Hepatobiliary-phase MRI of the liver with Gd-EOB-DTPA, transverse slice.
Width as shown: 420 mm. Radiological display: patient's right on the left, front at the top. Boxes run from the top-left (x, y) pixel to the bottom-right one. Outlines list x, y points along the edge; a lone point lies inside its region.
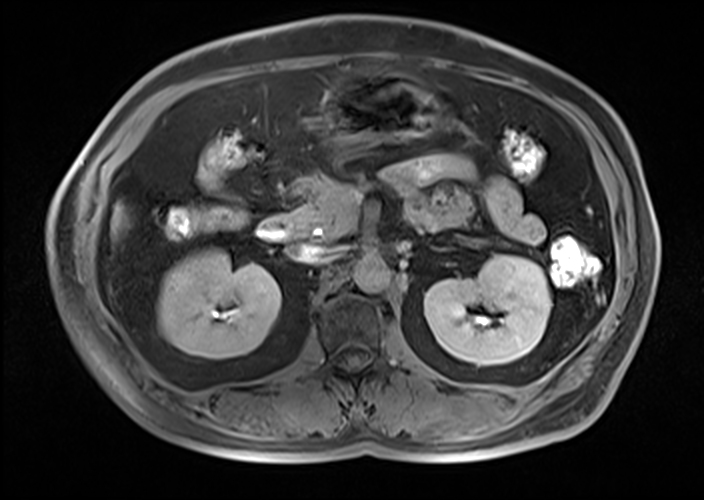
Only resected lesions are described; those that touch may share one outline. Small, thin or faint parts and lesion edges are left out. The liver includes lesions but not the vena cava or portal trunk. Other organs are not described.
Liver: (117, 220). Right back muscle group (paraspinal): outline 308,382 315,382 326,390 349,384 355,390 353,401 341,408 343,425 327,437 321,433 262,437 228,427 214,417 214,406 224,396 275,396 284,388. The left back muscle group (paraspinal) lies at outline 396,376 429,382 446,396 489,394 503,400 513,411 505,421 491,429 455,439 429,435 414,437 403,431 388,435 374,425 374,410 364,399 364,388 370,382 385,386.